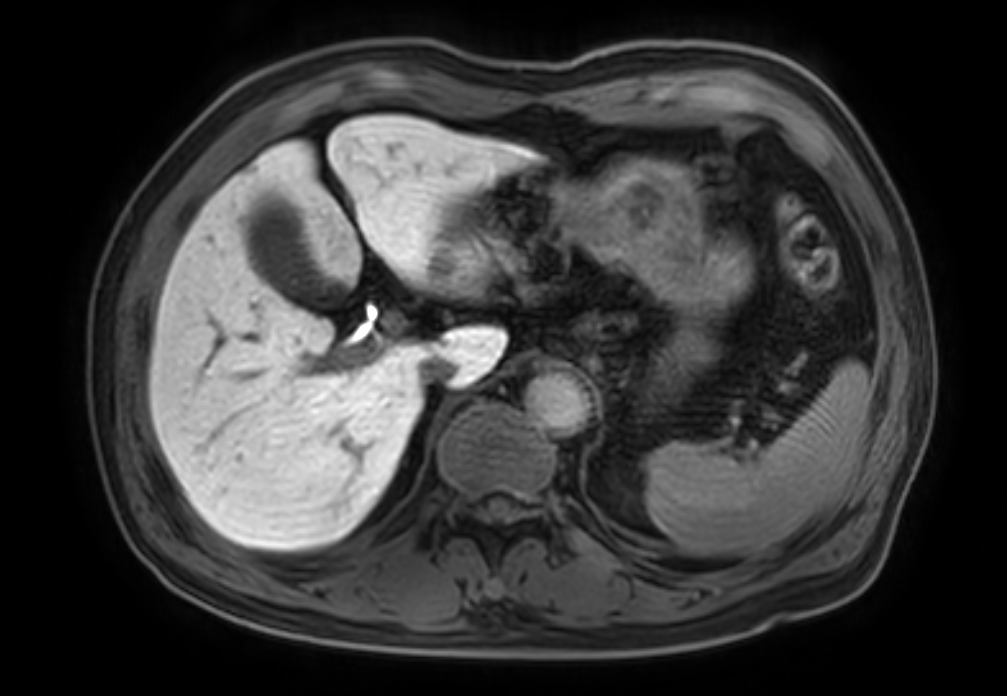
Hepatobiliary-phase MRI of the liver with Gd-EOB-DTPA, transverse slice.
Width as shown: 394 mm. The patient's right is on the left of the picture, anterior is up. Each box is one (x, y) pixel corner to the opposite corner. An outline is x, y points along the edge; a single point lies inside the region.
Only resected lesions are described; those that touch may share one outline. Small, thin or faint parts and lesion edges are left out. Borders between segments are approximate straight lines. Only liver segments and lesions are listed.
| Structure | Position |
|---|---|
| segment I | (406, 325) to (509, 388) |
| segment III | (327, 112) to (546, 299) |
| segment IV | outline 287,139 301,139 314,149 316,172 352,225 361,255 353,290 322,272 306,233 281,195 264,196 243,217 245,254 259,276 184,237 213,192 246,170 263,150 |
| segment V | outline 182,237 261,278 288,304 330,322 333,336 307,363 311,371 346,373 374,360 390,342 405,339 423,369 425,388 170,472 154,438 147,406 148,351 164,274 |
| segment VI | outline 424,389 422,409 379,497 354,525 330,541 294,550 235,545 199,520 170,474 |
No lesion that was later resected is cut by this slice.